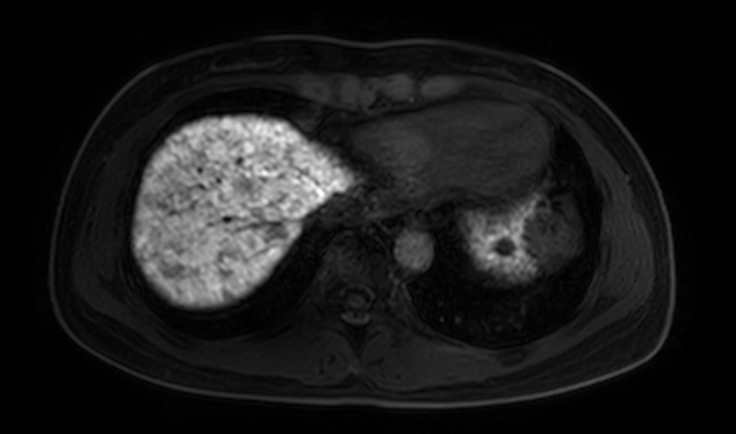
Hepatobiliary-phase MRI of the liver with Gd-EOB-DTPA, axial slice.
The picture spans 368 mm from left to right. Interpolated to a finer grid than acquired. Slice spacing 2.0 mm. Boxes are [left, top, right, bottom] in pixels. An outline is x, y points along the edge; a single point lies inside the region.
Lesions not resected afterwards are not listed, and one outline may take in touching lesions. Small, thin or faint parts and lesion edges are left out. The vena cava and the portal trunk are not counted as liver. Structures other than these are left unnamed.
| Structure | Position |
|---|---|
| liver | [134, 116, 347, 305] and [466, 194, 581, 279] |
| hepatic lesion | [496, 238, 513, 255] and [524, 194, 581, 269]; measuring 39 mm on this slice (largest piece); hypointense to the surrounding liver |